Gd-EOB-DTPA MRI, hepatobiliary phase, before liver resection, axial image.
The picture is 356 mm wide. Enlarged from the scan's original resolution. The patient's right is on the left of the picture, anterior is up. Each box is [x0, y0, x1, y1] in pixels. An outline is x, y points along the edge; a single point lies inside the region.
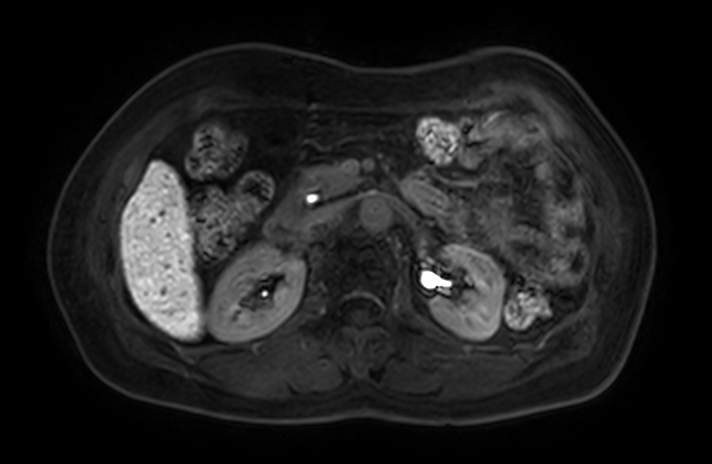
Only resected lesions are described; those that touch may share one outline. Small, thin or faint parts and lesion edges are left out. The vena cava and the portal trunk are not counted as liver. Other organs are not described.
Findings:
- Liver: outline 152,162 161,162 173,172 183,194 199,314 197,333 191,337 178,337 150,319 138,305 126,275 122,216
- Right back muscle group (paraspinal): outline 310,338 319,340 330,362 336,360 326,344 349,346 355,352 351,367 337,362 341,383 329,391 302,393 288,387 291,397 258,395 210,371 212,364 224,360 259,360
- Left back muscle group (paraspinal): outline 416,338 429,338 466,358 523,356 525,363 503,381 467,393 452,393 443,385 433,391 410,391 386,381 388,362 400,355 400,348 388,353 381,367 378,356 398,340 411,344
No resected lesion lies on this slice.